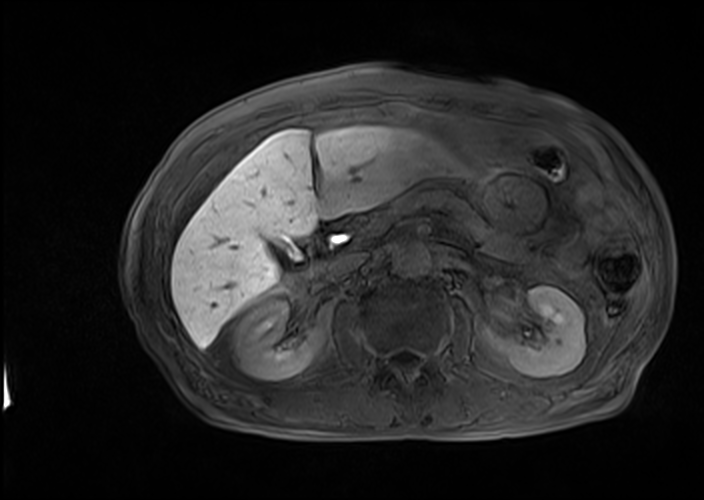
Gadoxetic acid (Gd-EOB-DTPA) enhanced liver MRI, hepatobiliary phase, transverse slice.
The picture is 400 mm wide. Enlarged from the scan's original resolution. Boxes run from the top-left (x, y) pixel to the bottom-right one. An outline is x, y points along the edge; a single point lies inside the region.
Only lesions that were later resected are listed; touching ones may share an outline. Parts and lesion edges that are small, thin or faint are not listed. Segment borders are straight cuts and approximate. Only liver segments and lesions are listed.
{"segment 3": "(316, 124) to (471, 217)", "segment 4": "outline 298,128 311,130 311,179 321,214 319,225 309,237 238,169 246,154 268,138", "segment 5": "outline 236,168 307,237 299,241 274,241 269,246 281,269 172,267 180,234 200,206", "segment 6": "(170, 268) to (281, 347)"}